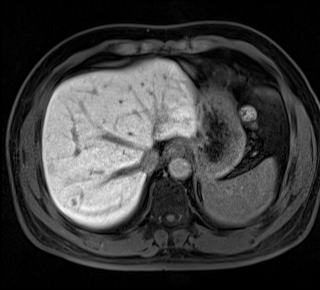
Gd-EOB-DTPA MRI, hepatobiliary phase, before liver resection, transverse slice.
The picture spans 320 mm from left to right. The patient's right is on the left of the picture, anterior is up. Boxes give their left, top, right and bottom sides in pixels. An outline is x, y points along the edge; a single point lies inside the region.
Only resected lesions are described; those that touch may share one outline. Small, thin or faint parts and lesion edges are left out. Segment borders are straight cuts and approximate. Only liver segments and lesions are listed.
Couinaud segment II: outline (154, 59) (173, 62) (190, 83) (197, 123) (193, 133) (189, 136) (178, 134) (164, 138) (153, 138) (152, 136) (142, 101) (136, 66). Couinaud segment IV: outline (131, 67) (135, 67) (137, 73) (141, 101) (152, 137) (152, 144) (142, 154) (106, 131) (53, 93) (62, 83) (74, 77) (98, 71) (124, 70). Couinaud segment VII is seen at outline (139, 167) (140, 171) (144, 174) (144, 180) (135, 205) (126, 215) (108, 224) (90, 225) (77, 221) (59, 208) (50, 193) (52, 190). Couinaud segment VIII: outline (53, 94) (106, 132) (141, 154) (138, 161) (139, 166) (49, 190) (43, 163) (42, 135) (47, 107). The hepatic lesion lies at outline (48, 156) (51, 157) (53, 159) (55, 159) (57, 163) (56, 174) (54, 176) (50, 176) (48, 174) (48, 172) (47, 171) (46, 158), located in Couinaud segment VIII, 22 mm across on this slice.